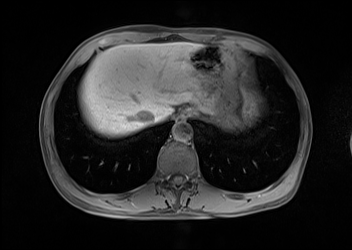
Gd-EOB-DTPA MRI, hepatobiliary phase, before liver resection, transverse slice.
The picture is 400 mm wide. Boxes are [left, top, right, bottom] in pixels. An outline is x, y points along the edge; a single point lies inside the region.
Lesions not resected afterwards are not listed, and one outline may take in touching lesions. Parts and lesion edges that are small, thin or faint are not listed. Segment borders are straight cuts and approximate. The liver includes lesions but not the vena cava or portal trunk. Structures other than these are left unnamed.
The liver lies at outline 170,42 202,44 202,46 189,54 189,65 200,83 199,92 190,100 170,103 169,106 174,111 158,122 154,122 153,115 146,109 137,113 131,118 140,120 143,124 134,132 129,131 111,137 97,132 82,110 81,84 90,65 102,52 112,47 125,44.
No lesion that was later resected is cut by this slice.